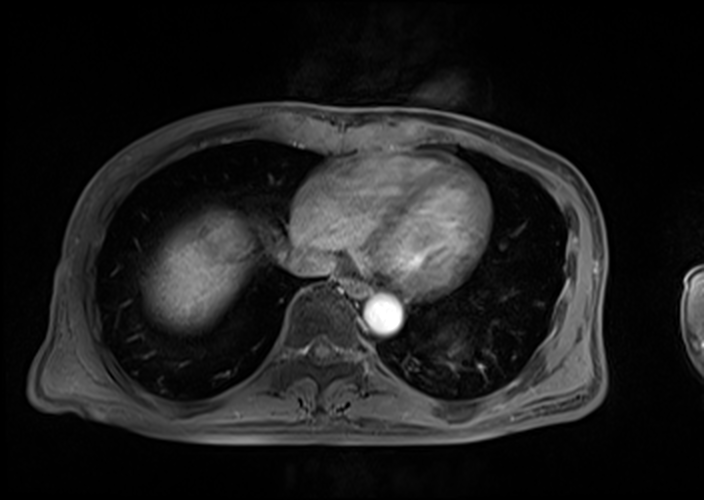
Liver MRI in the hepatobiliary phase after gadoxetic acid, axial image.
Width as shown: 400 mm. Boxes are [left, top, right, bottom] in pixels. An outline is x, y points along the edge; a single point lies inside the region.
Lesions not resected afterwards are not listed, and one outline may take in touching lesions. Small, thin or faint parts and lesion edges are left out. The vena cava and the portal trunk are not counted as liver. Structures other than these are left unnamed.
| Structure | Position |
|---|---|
| liver | outline 198,216 209,216 222,222 230,218 239,220 249,232 249,245 243,256 241,273 225,299 201,319 180,321 164,315 152,303 146,276 152,260 166,245 170,234 182,222 |
| hepatic lesion | outline 230,218 239,220 247,228 247,251 239,259 212,259 206,253 204,236 214,224; measuring 28 mm on this slice |